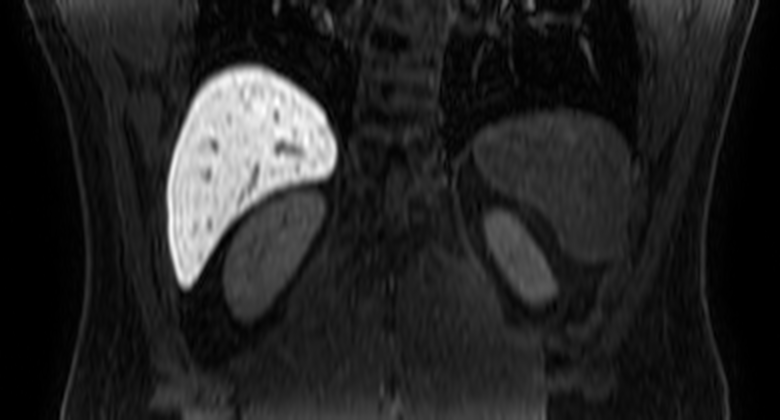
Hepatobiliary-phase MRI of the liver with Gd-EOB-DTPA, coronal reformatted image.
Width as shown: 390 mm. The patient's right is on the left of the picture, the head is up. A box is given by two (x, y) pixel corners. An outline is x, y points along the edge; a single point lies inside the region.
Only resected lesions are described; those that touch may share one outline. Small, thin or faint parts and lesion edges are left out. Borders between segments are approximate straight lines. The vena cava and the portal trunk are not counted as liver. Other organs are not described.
Located structures:
- Liver: outline (231, 64) (262, 68) (263, 76) (297, 96) (313, 97) (305, 102) (331, 129) (335, 141) (333, 174) (283, 183) (261, 195) (236, 223) (227, 225) (228, 231) (219, 233) (203, 270) (187, 289) (189, 294) (183, 295) (164, 246) (164, 197) (172, 194) (164, 177) (172, 141) (194, 89) (217, 68)
- Spleen: (474, 112)-(627, 259)
No lesion that was later resected is cut by this slice.